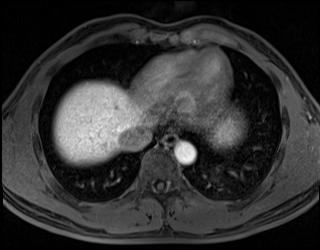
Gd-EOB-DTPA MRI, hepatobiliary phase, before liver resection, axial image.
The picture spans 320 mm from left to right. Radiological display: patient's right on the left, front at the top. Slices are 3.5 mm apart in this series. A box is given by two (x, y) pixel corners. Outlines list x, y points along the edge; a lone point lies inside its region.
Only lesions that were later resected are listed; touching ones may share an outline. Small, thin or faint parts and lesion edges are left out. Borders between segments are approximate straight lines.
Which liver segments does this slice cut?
Segments 2, 4, 7 and 8.
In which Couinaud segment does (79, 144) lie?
Segment 7.